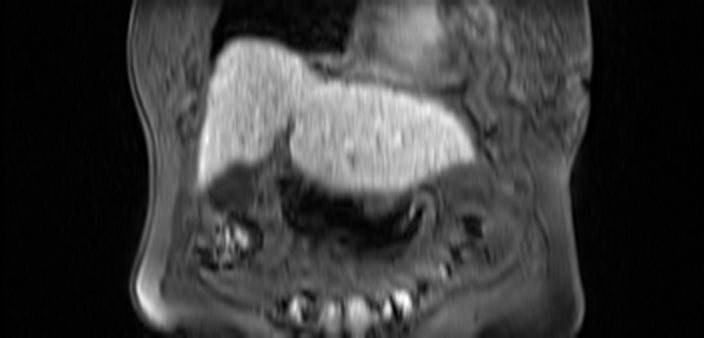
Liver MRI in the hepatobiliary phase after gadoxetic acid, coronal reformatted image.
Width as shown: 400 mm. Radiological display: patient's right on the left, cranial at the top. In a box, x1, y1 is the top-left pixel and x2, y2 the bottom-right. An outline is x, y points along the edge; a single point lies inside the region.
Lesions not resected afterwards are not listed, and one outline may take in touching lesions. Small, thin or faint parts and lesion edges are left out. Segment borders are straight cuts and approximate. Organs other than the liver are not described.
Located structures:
- Couinaud segment II: x1=300 y1=84 x2=445 y2=110
- Couinaud segment III: x1=290 y1=111 x2=477 y2=194
- Couinaud segment IV: outline 233,42 274,42 298,58 321,83 263,157 253,157 250,163 229,163 226,173 209,173 206,179 199,179 208,80